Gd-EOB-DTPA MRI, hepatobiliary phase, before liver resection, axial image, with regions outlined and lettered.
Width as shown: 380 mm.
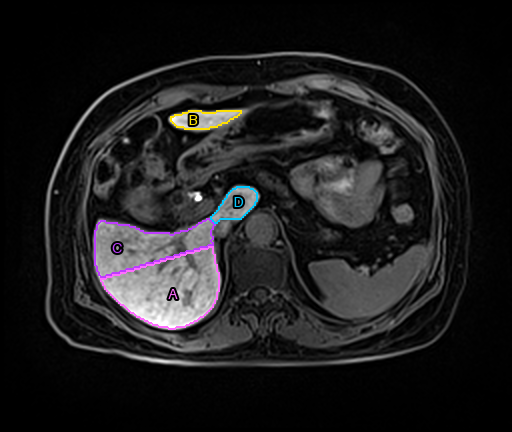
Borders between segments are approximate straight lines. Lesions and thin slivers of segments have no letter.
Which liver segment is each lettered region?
A: segment 6
B: segment 3
C: segment 5
D: segment 1